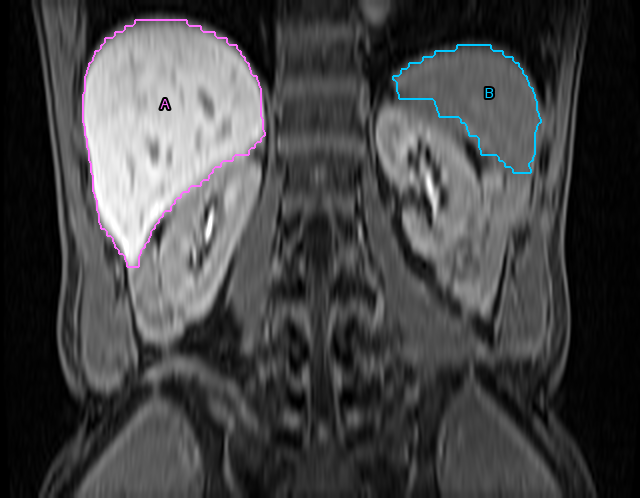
Hepatobiliary-phase MRI of the liver with Gd-EOB-DTPA, coronal reformatted image, with regions outlined and lettered.
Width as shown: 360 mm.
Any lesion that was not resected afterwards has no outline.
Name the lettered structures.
A: liver
B: spleen